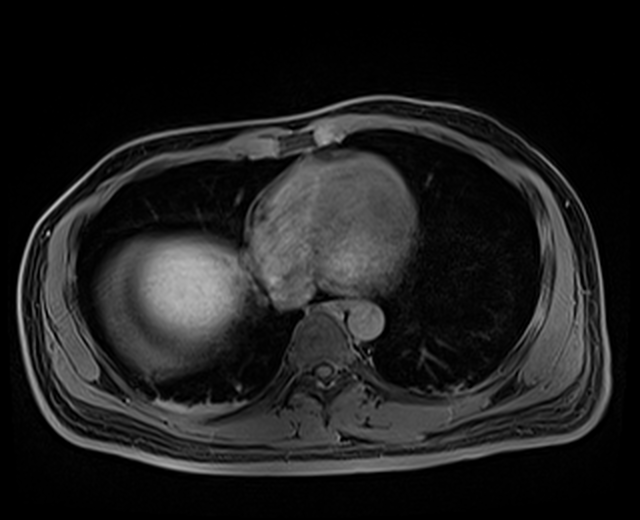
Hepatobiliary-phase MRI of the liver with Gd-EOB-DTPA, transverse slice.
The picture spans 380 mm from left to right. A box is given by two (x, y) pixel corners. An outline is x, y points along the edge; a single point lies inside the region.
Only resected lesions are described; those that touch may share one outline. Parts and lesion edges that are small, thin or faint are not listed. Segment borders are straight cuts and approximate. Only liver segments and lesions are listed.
{"Couinaud segment IV": "outline (184, 242) (189, 242) (190, 244) (207, 244) (208, 246) (213, 246) (214, 248) (221, 250) (224, 254) (229, 256) (231, 265) (233, 266) (233, 271) (227, 265) (224, 265) (223, 263) (208, 257) (205, 253) (190, 247) (187, 243)", "Couinaud segment VIII": "outline (180, 242) (227, 266) (235, 276) (233, 309) (217, 325) (168, 327) (152, 317) (142, 299) (140, 274) (144, 264) (156, 250)"}
This slice passes through no resected lesion.